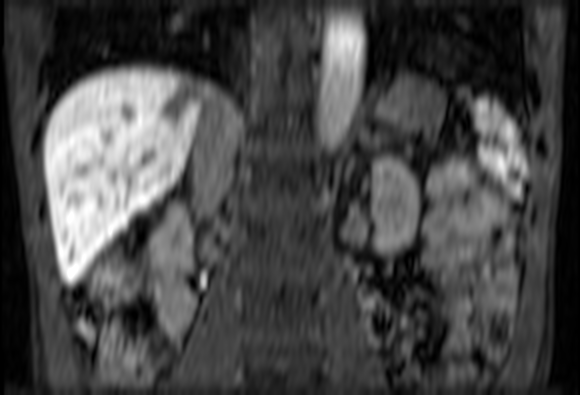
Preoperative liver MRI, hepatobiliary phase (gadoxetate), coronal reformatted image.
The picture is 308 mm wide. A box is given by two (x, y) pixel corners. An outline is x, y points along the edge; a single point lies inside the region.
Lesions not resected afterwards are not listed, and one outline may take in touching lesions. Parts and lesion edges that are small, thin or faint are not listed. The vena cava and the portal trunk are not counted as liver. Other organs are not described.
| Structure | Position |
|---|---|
| liver | outline (119, 66) (156, 66) (159, 72) (184, 72) (187, 79) (203, 80) (205, 97) (199, 106) (181, 169) (173, 182) (158, 196) (151, 196) (142, 210) (133, 210) (121, 228) (115, 229) (106, 243) (93, 251) (76, 275) (65, 275) (56, 248) (46, 182) (46, 133) (56, 106) (73, 86) (78, 86) (81, 79) (90, 79) (93, 72) (116, 72) |